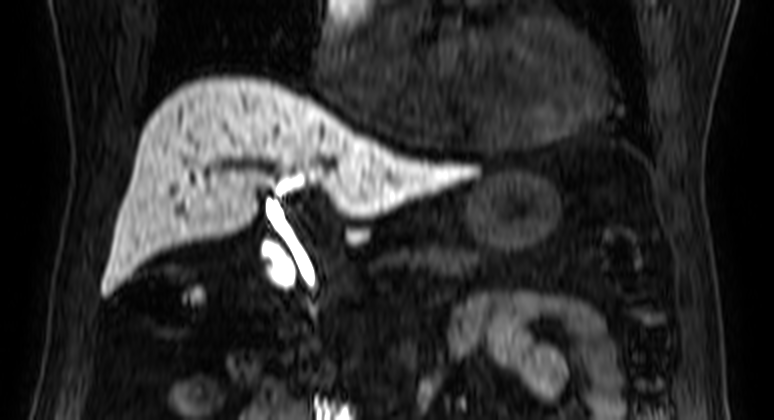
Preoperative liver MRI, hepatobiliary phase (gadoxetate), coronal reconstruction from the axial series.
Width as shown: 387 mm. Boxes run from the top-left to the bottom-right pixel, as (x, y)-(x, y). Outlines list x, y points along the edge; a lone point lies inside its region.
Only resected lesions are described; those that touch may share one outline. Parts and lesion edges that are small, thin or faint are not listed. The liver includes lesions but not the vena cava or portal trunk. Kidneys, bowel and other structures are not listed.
On this slice:
- Liver: outline (227, 72) (272, 76) (293, 96) (316, 100) (363, 136) (411, 156) (472, 164) (475, 170) (454, 183) (443, 183) (438, 191) (403, 195) (370, 215) (339, 211) (324, 183) (288, 179) (263, 183) (257, 189) (257, 214) (244, 227) (212, 239) (159, 247) (128, 279) (105, 291) (106, 269) (146, 121) (173, 92) (193, 80)